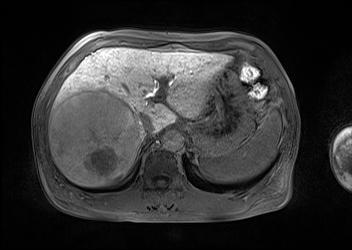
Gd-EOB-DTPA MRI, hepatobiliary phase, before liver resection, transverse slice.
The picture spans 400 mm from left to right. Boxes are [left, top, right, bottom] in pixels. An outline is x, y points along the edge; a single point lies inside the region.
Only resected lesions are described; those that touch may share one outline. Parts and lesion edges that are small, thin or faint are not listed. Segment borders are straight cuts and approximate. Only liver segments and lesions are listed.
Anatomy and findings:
- S1: outline 156,103 163,103 176,114 176,120 174,122 168,124 157,132 153,130 154,128 152,126 151,119 147,114 148,109
- S3: [161, 52, 234, 118]
- S4: outline 111,48 132,48 165,54 160,102 156,102 149,107 146,113 142,113 142,111 104,53 103,50
- S7: outline 76,69 136,115 139,115 144,137 136,150 131,164 130,173 116,184 108,186 85,186 78,184 58,167 50,151 48,140 50,113 62,86
- S8: outline 98,49 103,52 141,113 136,114 79,71 77,67 80,62 87,55
- Focal liver lesion: [50, 93, 138, 184]; located in S7; 108 mm across on this slice; darker than the surrounding parenchyma